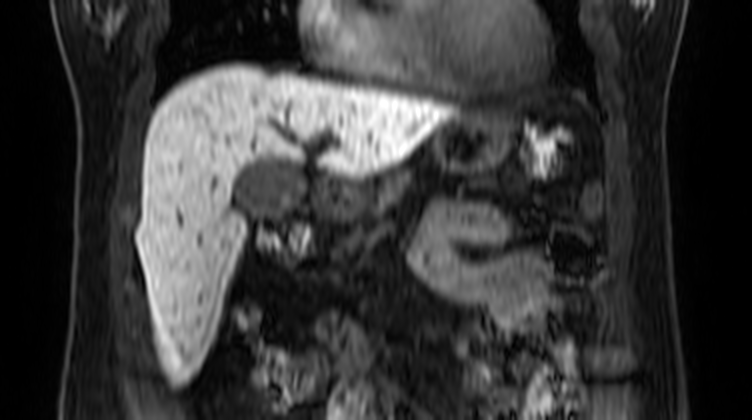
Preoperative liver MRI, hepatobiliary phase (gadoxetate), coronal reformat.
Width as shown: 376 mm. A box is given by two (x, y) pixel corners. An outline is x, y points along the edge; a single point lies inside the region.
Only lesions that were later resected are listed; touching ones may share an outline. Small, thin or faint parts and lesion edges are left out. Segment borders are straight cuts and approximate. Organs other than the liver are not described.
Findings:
- Segment II (left lateral section, superior): (332, 88)-(455, 139)
- Segment III (left lateral section, inferior): (320, 140)-(417, 179)
- Segment IV (left medial section): (234, 64)-(341, 163)
- Segment V (right anterior section, inferior): (136, 172)-(245, 383)
- Segment VIII (right anterior section, superior): (144, 68)-(243, 171)
No lesion that was later resected is cut by this slice.